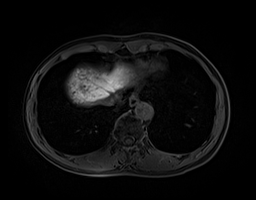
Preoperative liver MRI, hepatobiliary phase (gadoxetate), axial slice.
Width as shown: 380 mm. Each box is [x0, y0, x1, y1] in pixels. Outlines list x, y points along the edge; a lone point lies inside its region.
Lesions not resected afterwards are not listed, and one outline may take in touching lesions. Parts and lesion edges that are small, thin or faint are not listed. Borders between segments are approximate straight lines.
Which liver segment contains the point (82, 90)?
Segment VIII (right anterior section, superior).
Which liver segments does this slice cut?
Segments II, IV and VIII.
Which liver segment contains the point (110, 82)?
Segment IV (left medial section).
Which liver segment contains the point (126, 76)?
Segment II (left lateral section, superior).
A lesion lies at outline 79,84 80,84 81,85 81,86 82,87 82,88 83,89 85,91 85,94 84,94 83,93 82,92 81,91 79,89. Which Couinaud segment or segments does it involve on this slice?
Segment VIII.